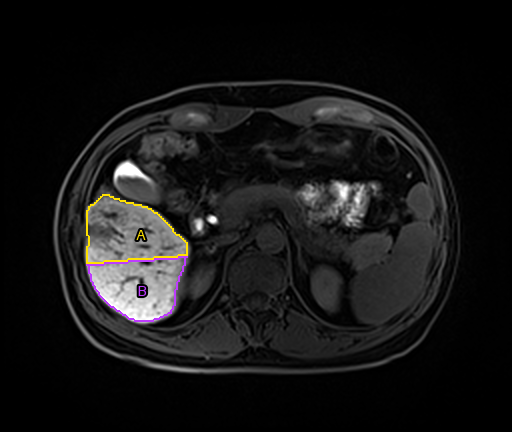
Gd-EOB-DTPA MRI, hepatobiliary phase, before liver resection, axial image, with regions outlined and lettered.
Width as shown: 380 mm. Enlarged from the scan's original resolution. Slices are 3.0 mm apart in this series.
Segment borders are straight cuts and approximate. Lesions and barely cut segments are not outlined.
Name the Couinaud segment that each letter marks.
A: segment V
B: segment VI